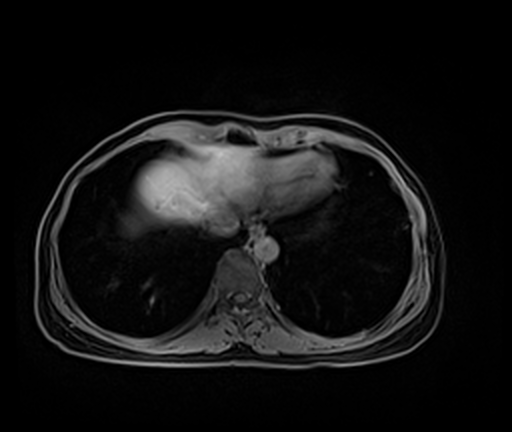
Gd-EOB-DTPA MRI, hepatobiliary phase, before liver resection, axial slice.
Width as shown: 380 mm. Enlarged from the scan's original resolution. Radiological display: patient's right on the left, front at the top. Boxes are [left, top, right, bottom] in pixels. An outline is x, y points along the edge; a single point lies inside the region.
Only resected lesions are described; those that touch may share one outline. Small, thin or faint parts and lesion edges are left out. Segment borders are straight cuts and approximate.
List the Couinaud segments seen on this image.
Segments II, IV and VIII.
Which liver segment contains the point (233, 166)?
Segment II.
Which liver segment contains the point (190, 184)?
Segment IV.